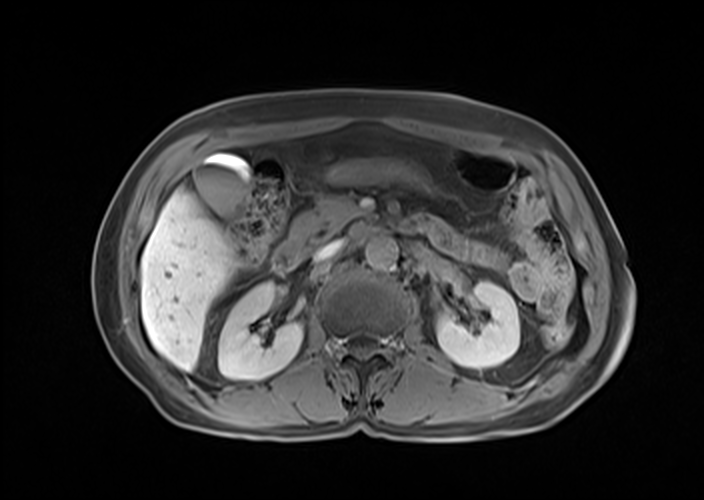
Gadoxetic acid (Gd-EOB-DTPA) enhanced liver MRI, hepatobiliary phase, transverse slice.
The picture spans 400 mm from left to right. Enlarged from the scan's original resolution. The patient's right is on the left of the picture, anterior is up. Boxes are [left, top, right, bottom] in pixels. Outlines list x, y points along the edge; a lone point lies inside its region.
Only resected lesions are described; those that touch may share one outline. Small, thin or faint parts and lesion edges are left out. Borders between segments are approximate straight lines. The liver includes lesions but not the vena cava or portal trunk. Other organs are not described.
Liver: [142, 192, 229, 369]. The right paraspinal muscle group is seen at [220, 364, 357, 425]. The left paraspinal muscle group occupies [370, 356, 503, 425].
No resected lesion lies on this slice.